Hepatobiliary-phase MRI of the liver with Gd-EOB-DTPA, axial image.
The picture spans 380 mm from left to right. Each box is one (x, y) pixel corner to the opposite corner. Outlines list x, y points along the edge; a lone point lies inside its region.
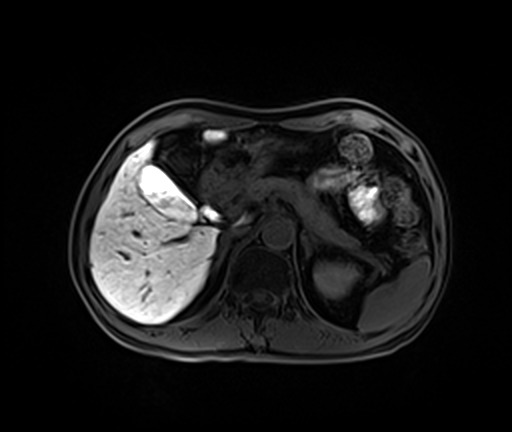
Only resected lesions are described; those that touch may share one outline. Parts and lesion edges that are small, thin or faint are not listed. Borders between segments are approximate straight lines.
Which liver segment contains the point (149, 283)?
S6.
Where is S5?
Outline 122,166 135,172 137,193 160,216 172,222 183,222 190,228 213,228 217,232 215,241 168,241 90,247 96,216.
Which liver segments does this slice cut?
S4, S5 and S6.